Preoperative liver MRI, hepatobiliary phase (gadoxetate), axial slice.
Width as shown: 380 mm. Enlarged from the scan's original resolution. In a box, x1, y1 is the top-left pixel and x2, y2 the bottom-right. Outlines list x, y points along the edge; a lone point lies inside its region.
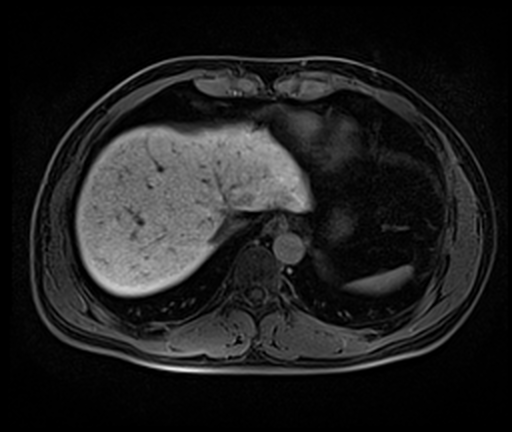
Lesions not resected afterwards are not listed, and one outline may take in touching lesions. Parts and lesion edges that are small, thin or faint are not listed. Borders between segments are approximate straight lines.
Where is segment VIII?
Outline 96,162 124,178 221,220 217,229 211,237 203,239 84,261 76,231 76,212 84,182.
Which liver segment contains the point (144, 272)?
Segment VII.
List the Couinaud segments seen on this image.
Segments II, IV, VII and VIII.